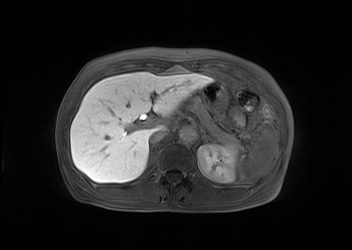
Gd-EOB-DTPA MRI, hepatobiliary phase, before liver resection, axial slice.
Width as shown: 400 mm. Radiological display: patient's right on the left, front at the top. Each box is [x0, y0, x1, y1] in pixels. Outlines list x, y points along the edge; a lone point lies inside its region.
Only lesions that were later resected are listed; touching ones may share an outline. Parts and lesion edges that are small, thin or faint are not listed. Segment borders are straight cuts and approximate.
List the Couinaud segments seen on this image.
Segments III, IV, V and VI.
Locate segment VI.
Outline 71,135 148,137 146,164 142,172 131,180 124,182 96,182 74,163 71,150.
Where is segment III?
Outline 179,75 202,75 212,80 187,94 176,104 172,111 166,115 156,113 153,109 153,104 157,95 154,91 152,91 155,76 168,77.
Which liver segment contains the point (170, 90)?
Segment III.